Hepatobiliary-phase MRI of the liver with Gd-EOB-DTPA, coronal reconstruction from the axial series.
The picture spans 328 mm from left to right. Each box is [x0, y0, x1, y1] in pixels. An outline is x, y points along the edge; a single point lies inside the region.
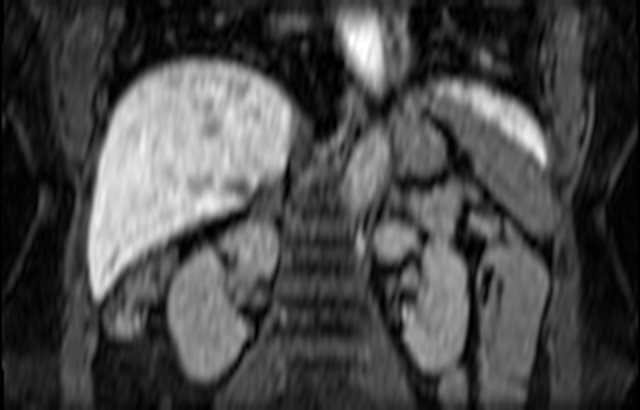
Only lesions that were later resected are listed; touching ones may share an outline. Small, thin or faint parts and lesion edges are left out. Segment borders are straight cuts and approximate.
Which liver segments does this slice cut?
Segments II, V, VI, VII and VIII.
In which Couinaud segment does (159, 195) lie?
Segment VI.
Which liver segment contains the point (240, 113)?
Segment VII.
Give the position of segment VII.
Outline 162,62 238,62 241,68 260,68 269,82 280,82 291,110 287,156 146,156 176,128 177,116 192,116 198,107 187,102 184,88 175,88 164,74 156,73.
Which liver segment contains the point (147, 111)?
Segment VIII.
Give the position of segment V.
Outline 99,157 121,158 120,190 94,190 96,182 96,165.